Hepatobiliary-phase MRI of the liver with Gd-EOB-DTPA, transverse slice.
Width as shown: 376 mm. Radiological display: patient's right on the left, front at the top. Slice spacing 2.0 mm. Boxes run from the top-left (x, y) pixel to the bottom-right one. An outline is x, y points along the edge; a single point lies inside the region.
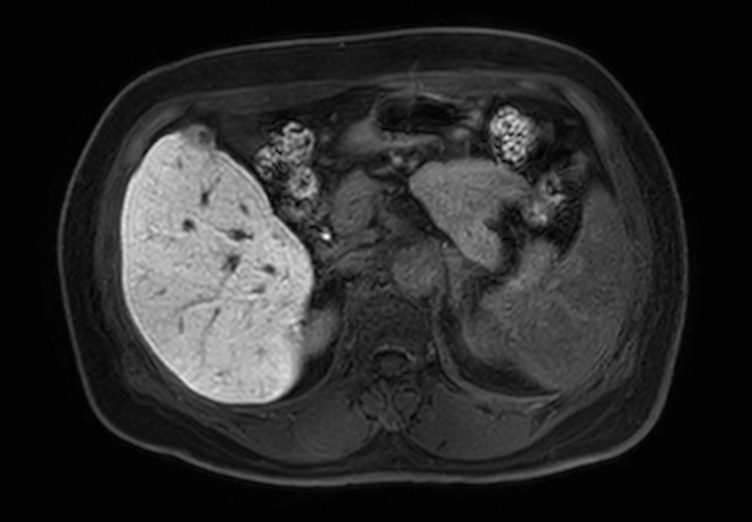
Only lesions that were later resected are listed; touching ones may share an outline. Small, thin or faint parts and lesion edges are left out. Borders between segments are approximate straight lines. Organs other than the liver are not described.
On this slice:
- Segment V: (190, 210)
- Segment VI: (232, 339)
- Liver lesion: (182, 124) to (215, 149); in segment V; 18 mm across on this slice; hypointense to the surrounding liver